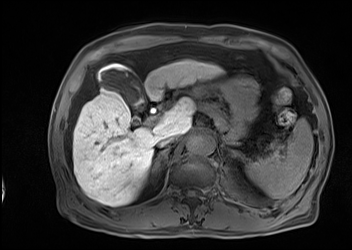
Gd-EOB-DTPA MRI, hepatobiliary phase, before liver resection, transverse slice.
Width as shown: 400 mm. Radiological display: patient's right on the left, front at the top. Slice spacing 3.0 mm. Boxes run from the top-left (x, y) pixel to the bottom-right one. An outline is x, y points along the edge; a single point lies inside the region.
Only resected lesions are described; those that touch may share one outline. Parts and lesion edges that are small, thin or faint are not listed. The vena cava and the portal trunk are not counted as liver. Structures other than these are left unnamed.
The liver lies at outline 102,89 120,96 130,113 128,129 131,132 139,128 152,131 165,111 169,111 182,97 188,97 196,104 191,116 191,126 184,133 155,142 150,163 136,195 129,202 119,205 105,204 88,196 74,172 74,130 82,108 and outline 186,60 216,66 221,70 221,72 211,78 197,79 182,86 170,87 165,85 162,98 160,100 151,100 145,87 146,78 149,74 164,66. The spleen is seen at outline 301,120 307,122 311,137 311,152 306,168 293,190 283,197 271,196 251,176 251,166 254,163 281,160 285,157 288,145 294,137 296,125.
No lesion that was later resected is cut by this slice.